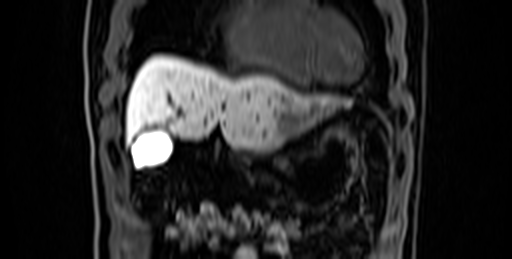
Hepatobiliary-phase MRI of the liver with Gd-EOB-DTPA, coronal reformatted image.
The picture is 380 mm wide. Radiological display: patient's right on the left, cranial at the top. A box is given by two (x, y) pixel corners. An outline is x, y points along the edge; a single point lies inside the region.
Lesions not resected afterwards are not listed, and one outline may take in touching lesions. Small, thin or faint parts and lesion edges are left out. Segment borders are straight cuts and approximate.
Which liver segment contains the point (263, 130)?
S3.
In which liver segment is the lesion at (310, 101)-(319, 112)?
S2, partly also S3.
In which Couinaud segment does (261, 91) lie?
S2.
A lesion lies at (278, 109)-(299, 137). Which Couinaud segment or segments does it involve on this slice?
S3.
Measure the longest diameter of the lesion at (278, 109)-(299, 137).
About 24 mm.
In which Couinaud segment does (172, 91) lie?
S4.
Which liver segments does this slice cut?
S2, S3, S4 and S8.
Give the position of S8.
Outline (129, 101) (129, 132) (135, 138) (132, 145) (126, 145) (126, 110).